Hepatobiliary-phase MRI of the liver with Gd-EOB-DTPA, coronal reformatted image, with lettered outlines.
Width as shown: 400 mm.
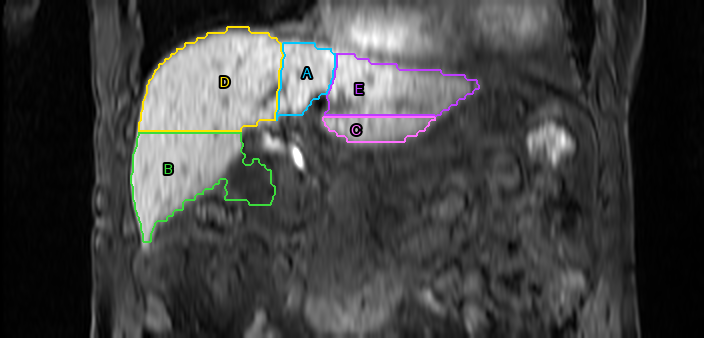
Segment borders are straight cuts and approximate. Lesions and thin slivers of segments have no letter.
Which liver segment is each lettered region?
A: S4
B: S5
C: S3
D: S8
E: S2